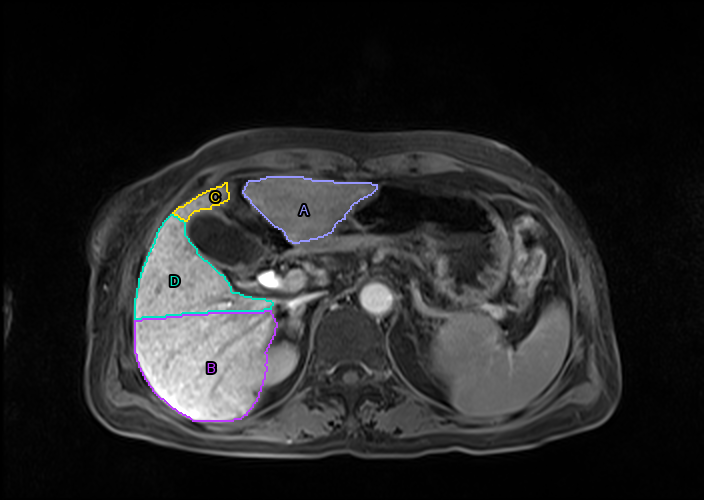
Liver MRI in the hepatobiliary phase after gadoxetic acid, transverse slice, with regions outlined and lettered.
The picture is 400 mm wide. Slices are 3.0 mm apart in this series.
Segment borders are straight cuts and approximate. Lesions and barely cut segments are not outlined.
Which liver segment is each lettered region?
A: S3
B: S6
C: S4
D: S5